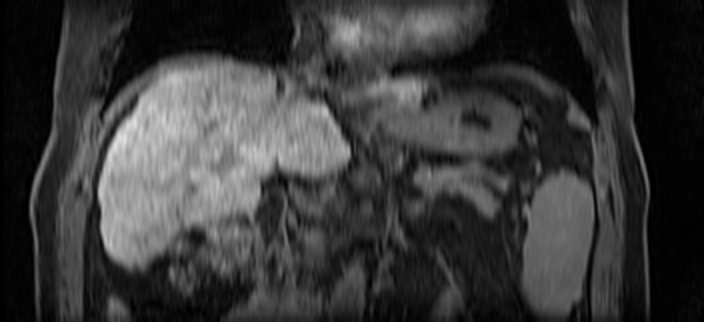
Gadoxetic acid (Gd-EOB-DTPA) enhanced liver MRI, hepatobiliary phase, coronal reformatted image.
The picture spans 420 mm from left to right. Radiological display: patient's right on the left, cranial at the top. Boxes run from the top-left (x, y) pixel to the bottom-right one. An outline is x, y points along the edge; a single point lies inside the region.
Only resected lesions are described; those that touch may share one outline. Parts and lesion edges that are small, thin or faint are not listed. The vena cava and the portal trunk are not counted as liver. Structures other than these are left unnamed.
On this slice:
- Liver: outline 187,60 232,60 272,75 279,96 323,101 351,159 332,175 293,175 280,169 265,135 259,154 271,174 259,177 254,210 197,215 173,232 162,256 125,266 108,255 100,235 104,157 158,71 and point (404, 88)
- Spleen: outline 553,176 576,176 583,182 589,197 589,215 593,217 585,265 579,273 573,300 567,303 568,316 541,316 540,308 524,290 524,242 528,240 532,207 536,204 540,187 546,186
No resected lesion lies on this slice.